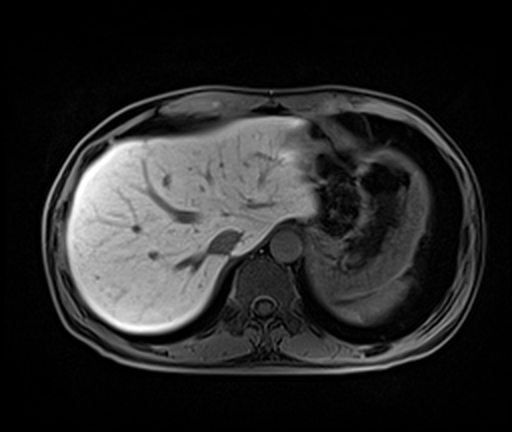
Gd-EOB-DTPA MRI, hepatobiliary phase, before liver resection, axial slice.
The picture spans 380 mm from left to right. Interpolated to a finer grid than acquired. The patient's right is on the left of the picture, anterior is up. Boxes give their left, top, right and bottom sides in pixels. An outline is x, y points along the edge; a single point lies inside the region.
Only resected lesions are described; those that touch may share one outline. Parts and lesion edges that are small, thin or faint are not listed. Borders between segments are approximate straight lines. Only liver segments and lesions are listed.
Segment 1 is seen at outline (230, 214) (247, 216) (265, 222) (271, 226) (271, 229) (249, 251) (241, 255) (234, 255) (234, 248) (240, 236) (231, 229) (222, 229) (224, 218). Segment 2 is seen at outline (264, 116) (301, 120) (305, 135) (319, 144) (319, 149) (303, 168) (303, 177) (311, 184) (315, 200) (315, 211) (307, 217) (286, 217) (270, 225) (232, 213) (192, 139) (194, 134) (215, 130) (236, 120). Segment 4 occupies outline (168, 136) (191, 136) (231, 212) (223, 218) (221, 225) (88, 173) (88, 168) (116, 144) (128, 140) (149, 140). Segment 7 lies at outline (204, 250) (223, 256) (225, 263) (215, 278) (205, 305) (191, 319) (171, 329) (122, 329) (98, 315) (78, 289) (78, 282) (83, 284) (107, 278). Segment 8 occupies outline (86, 172) (186, 214) (209, 220) (221, 226) (221, 231) (203, 251) (76, 283) (68, 257) (68, 220) (72, 213) (76, 190).
No resected lesion lies on this slice.